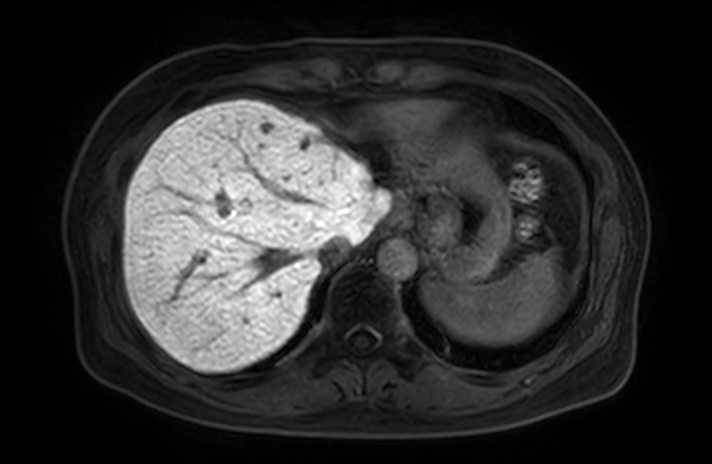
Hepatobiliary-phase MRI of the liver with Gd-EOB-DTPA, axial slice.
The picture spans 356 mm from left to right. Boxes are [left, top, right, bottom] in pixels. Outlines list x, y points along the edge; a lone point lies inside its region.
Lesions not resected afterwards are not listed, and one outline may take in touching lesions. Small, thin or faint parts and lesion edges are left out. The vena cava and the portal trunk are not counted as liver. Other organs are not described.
Anatomy and findings:
- Liver: [124, 100, 389, 371]
- Spleen: [428, 248, 561, 337]
This slice passes through no resected lesion.